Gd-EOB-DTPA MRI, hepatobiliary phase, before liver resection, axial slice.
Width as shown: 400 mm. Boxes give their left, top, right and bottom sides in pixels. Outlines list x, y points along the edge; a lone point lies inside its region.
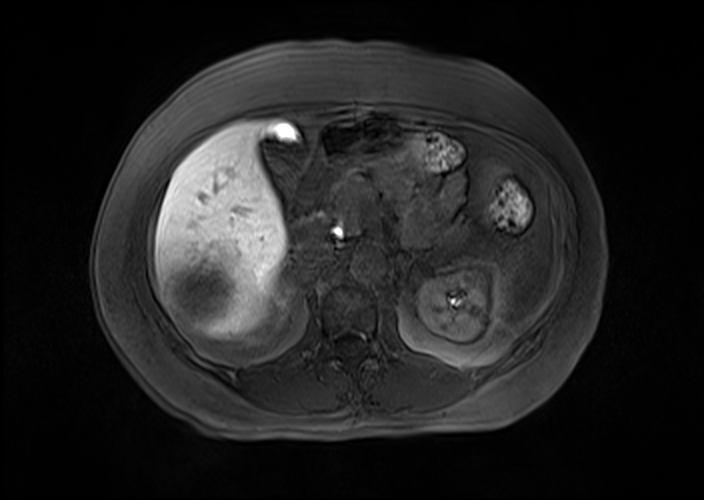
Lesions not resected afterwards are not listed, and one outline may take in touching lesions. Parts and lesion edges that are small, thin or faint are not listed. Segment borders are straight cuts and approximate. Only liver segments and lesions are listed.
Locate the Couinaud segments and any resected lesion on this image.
Segment 5 is seen at outline (240, 122) (249, 122) (253, 126) (255, 159) (281, 216) (285, 237) (279, 253) (277, 249) (160, 213) (166, 184) (184, 158) (204, 140). Segment 6: outline (158, 212) (277, 250) (279, 259) (261, 298) (261, 313) (251, 327) (231, 333) (210, 333) (182, 321) (168, 307) (154, 269) (154, 228). Lesion: left=168, top=266, right=233, bottom=319, in segment 6, measuring 38 mm on this slice, hypointense relative to the liver.